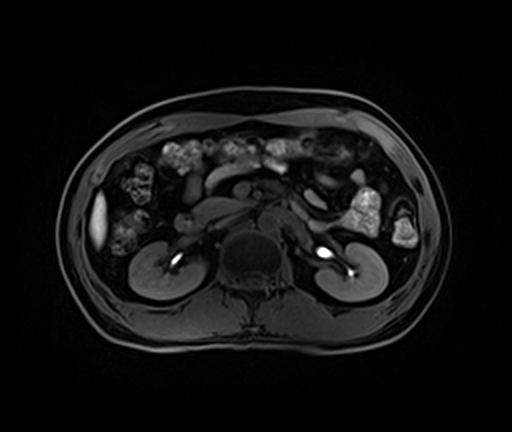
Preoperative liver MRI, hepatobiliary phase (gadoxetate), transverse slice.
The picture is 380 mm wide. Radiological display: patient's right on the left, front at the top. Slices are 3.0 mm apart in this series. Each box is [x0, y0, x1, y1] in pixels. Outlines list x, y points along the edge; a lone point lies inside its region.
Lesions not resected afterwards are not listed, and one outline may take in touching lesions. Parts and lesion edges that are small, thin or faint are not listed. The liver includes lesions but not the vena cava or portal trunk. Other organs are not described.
Liver: outline 98,194 105,200 105,237 99,249 92,241 92,210. Right paraspinal muscle group: outline 212,288 219,288 226,296 241,298 247,304 247,315 241,320 237,331 211,335 150,335 134,321 134,314 177,314 189,306 196,296 201,296. The left paraspinal muscle group lies at outline 286,292 297,292 334,316 373,314 373,323 365,331 353,335 268,335 258,325 254,310 258,304 269,302 276,296 281,300.